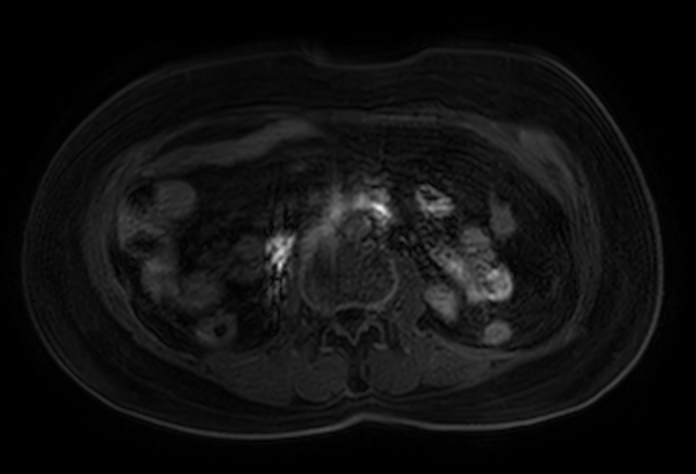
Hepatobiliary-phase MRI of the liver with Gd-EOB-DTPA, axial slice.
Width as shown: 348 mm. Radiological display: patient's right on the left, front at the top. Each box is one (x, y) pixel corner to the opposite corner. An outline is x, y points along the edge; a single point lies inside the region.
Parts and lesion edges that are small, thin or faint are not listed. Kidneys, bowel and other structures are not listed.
Right paraspinal muscle group: outline 284,344 306,362 328,354 341,356 339,391 323,401 308,401 294,385 293,399 285,405 266,405 242,397 220,381 222,368 267,356. Left paraspinal muscle group: outline 408,332 441,344 468,360 481,360 489,365 477,377 461,383 426,385 420,375 417,387 394,395 391,389 382,389 370,377 372,366 368,358 395,348.